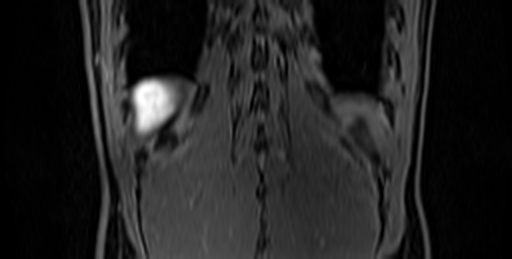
Hepatobiliary-phase MRI of the liver with Gd-EOB-DTPA, coronal reformat.
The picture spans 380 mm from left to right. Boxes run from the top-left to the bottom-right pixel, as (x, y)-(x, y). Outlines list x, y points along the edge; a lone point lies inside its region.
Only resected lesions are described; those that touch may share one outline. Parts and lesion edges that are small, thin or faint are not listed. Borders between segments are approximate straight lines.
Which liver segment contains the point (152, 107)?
Segment 6.
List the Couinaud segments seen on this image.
Segments 6 and 7.